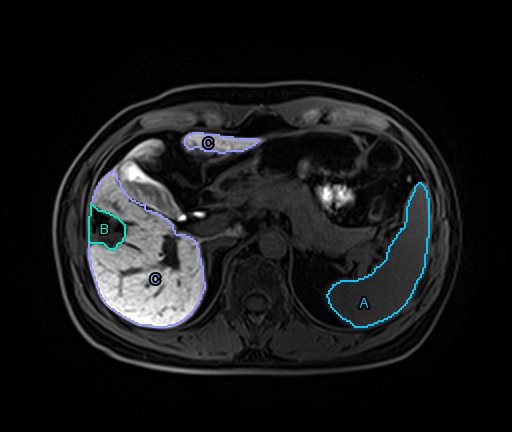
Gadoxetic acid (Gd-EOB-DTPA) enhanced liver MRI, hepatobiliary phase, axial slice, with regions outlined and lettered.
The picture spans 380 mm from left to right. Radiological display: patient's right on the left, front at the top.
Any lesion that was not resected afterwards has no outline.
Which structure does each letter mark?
A: spleen
B: focal liver lesion (later resected)
C: liver